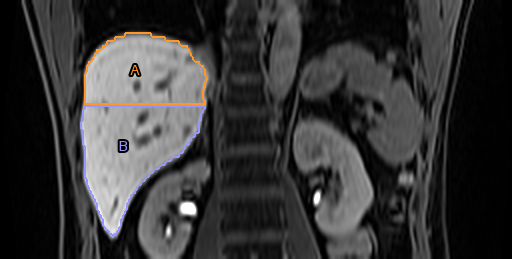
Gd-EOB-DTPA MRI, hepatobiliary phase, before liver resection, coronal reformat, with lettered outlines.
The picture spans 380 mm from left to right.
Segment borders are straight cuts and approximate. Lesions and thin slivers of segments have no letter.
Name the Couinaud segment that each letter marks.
A: segment VII
B: segment VI